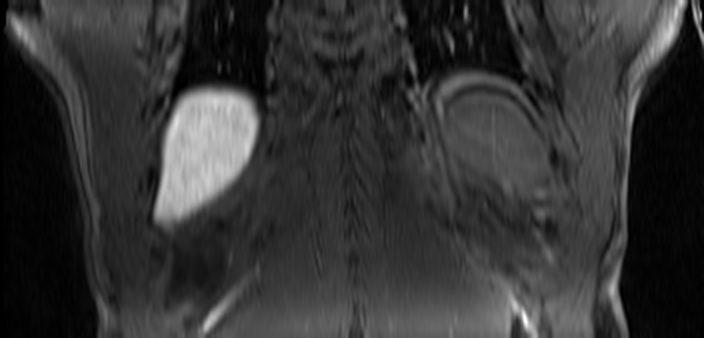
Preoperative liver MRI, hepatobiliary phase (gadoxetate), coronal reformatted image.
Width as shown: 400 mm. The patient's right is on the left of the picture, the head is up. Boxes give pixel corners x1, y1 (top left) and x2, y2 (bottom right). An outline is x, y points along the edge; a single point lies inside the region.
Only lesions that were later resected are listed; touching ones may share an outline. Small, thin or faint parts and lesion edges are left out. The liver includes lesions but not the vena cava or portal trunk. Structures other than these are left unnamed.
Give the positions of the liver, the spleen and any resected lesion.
The liver is seen at x1=156 y1=90 x2=255 y2=221. The spleen occupies x1=462 y1=100 x2=537 y2=184.